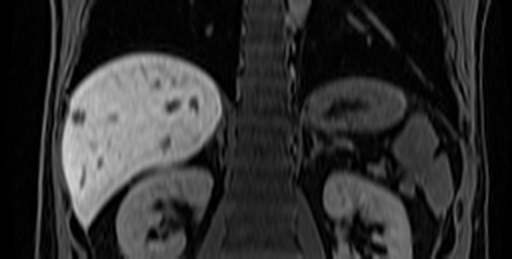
Gd-EOB-DTPA MRI, hepatobiliary phase, before liver resection, coronal reconstruction from the axial series.
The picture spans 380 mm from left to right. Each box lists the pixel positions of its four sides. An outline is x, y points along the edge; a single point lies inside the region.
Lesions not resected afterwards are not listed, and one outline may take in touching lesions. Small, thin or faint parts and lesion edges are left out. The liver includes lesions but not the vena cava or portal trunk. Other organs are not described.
The liver occupies left=62, top=53, right=221, bottom=226. The spleen is seen at outline (415, 113) (422, 113) (427, 124) (431, 126) (435, 138) (435, 156) (446, 158) (449, 163) (453, 193) (445, 209) (436, 209) (426, 201) (428, 195) (422, 179) (408, 168) (398, 152) (400, 138). The hepatic lesion is seen at left=70, top=105, right=87, bottom=128, longest diameter 18 mm here, hypointense to the surrounding liver.